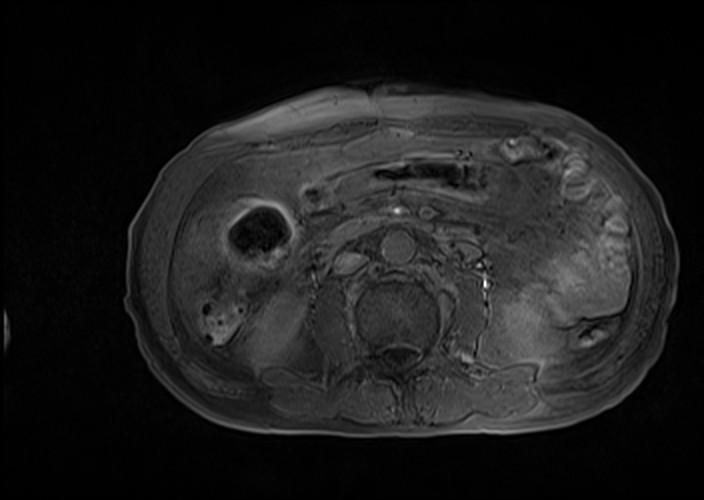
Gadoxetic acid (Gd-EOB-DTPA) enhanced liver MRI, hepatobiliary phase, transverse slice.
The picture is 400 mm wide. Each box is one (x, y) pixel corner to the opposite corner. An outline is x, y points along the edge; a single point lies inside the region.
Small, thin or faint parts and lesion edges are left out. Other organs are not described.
The right paraspinal muscle group lies at (363, 402). The left paraspinal muscle group is seen at (408, 380) to (529, 421).